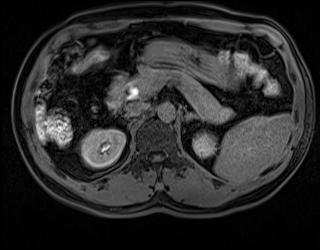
Liver MRI in the hepatobiliary phase after gadoxetic acid, axial slice.
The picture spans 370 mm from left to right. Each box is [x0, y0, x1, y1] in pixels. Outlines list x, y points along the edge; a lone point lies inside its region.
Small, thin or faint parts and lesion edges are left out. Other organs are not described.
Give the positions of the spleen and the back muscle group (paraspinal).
The spleen lies at [216, 115, 290, 180]. The right back muscle group (paraspinal) lies at [86, 169, 156, 202]. Left back muscle group (paraspinal): [162, 168, 236, 204].